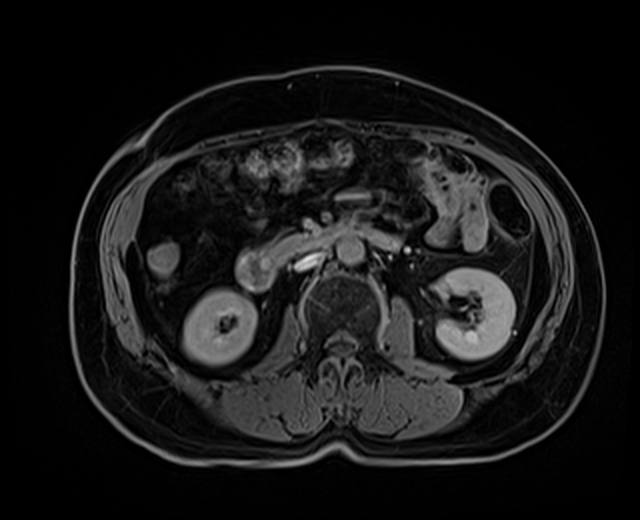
Gadoxetic acid (Gd-EOB-DTPA) enhanced liver MRI, hepatobiliary phase, transverse slice.
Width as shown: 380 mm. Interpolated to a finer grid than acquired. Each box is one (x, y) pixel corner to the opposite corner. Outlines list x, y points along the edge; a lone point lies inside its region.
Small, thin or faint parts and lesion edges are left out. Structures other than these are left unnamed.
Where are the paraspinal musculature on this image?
The right paraspinal musculature is seen at outline 292,376 301,376 308,388 322,378 335,378 335,393 323,410 323,423 313,433 290,433 287,441 270,441 242,433 226,419 222,409 222,394 226,390. The left paraspinal musculature occupies outline 354,376 378,384 391,378 412,386 451,386 461,392 461,407 455,419 427,433 396,439 379,431 362,431 362,412 358,411 356,400 350,395 350,380.